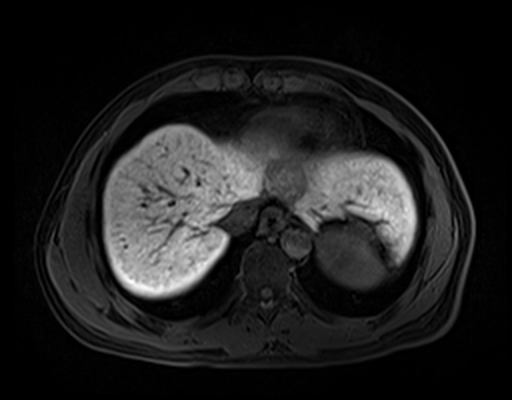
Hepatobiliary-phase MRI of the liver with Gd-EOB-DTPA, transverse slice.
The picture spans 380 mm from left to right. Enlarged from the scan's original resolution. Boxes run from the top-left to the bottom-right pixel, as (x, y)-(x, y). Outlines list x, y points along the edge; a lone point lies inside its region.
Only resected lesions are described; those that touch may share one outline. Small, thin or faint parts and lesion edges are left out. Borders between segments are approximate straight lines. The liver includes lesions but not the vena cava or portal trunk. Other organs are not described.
Anatomy and findings:
- Liver: outline (176, 124) (216, 144) (265, 138) (306, 158) (361, 154) (393, 164) (413, 208) (403, 263) (378, 233) (381, 219) (346, 211) (312, 227) (293, 201) (272, 199) (262, 187) (213, 222) (227, 241) (203, 273) (169, 293) (132, 291) (116, 275) (104, 239) (106, 184) (122, 156)
- Spleen: outline (342, 230) (357, 232) (367, 245) (373, 248) (375, 257) (383, 266) (383, 275) (375, 283) (346, 285) (324, 267) (322, 242) (330, 234)
- Hepatic lesion: outline (272, 158) (283, 158) (301, 164) (305, 176) (305, 191) (299, 199) (278, 201) (268, 197) (266, 164); lying in segment 2; measuring 37 mm on this slice; darker than the surrounding parenchyma